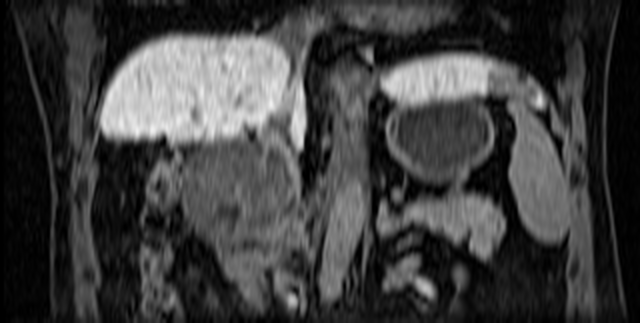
Gadoxetic acid (Gd-EOB-DTPA) enhanced liver MRI, hepatobiliary phase, coronal reformat.
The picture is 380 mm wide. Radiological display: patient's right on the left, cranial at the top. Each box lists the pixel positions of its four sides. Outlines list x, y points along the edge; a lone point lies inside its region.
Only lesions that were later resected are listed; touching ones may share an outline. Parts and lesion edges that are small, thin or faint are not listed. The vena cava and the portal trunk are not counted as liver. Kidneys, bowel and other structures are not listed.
The liver occupies left=102, top=35, right=311, bottom=261 and left=382, top=56, right=543, bottom=105. The spleen lies at left=512, top=106, right=569, bottom=241. Lesion 1: left=182, top=121, right=311, bottom=261, 98 mm across on this slice, darker than the surrounding parenchyma. Lesion 2 is seen at left=484, top=61, right=539, bottom=105, longest diameter 36 mm here, darker than the surrounding parenchyma.